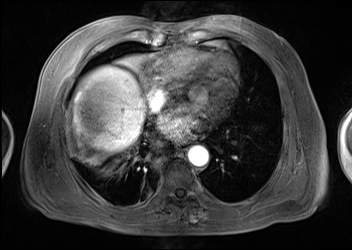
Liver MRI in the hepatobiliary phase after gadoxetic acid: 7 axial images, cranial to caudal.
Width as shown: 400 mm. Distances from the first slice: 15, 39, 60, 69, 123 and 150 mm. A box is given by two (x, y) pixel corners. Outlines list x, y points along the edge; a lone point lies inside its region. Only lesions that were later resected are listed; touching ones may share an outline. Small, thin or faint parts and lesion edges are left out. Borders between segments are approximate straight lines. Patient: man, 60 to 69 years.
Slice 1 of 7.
Seen here: segment VIII. Hepatic lesion at (77, 79)-(109, 136), in segment VIII, 68 mm across on this slice, darker than the surrounding parenchyma.
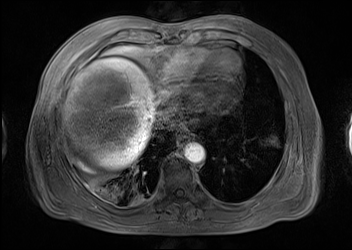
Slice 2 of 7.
Seen here: segments IV, VII and VIII. Hepatic lesion at (69, 67)-(141, 151), in segment VIII, measuring 97 mm on this slice, hypointense relative to the liver.
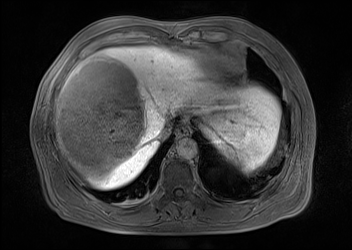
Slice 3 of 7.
Seen here: segments II, IV, VII and VIII. Hepatic lesion at (58, 56)-(147, 175), lying in segment VIII, measuring 137 mm on this slice, hypointense relative to the liver.
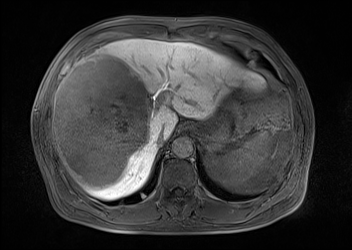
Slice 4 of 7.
Seen here: segments I, II, IV, VII and VIII. Hepatic lesion at (55, 52)-(150, 189), located in segment VIII, 158 mm across on this slice, hypointense to the surrounding liver.
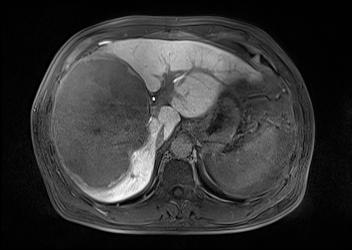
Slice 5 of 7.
Seen here: segments I, III, IV, V and VI. Hepatic lesion at (54, 52)-(149, 188), in segment V, longest diameter 156 mm here, hypointense relative to the liver.
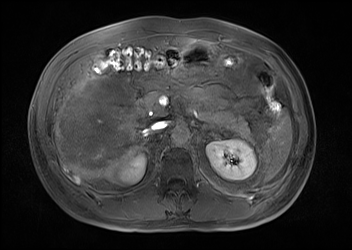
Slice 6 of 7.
Seen here: segments V and VI. Hepatic lesion at (54, 79)-(132, 183), lying in segment V, 124 mm across on this slice.
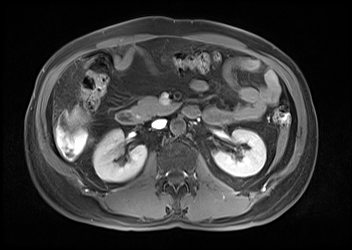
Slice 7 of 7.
Seen here: the liver. Hepatic lesion at (57, 106)-(88, 159), longest diameter 62 mm here.
Impression: hepatic lesion in segments V and VIII, up to 158 mm across; later resected. Pathology result on record: hepatocellular carcinoma.